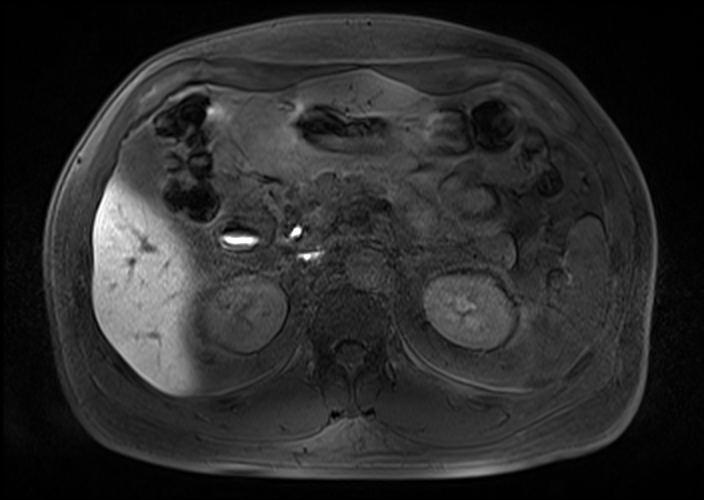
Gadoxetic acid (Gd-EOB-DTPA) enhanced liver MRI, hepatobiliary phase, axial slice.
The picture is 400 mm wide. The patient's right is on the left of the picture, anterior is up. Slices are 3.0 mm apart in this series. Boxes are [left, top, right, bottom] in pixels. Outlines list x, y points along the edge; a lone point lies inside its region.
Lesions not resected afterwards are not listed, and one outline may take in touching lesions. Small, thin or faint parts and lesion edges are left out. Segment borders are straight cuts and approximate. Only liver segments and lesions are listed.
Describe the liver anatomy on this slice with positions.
Segment V occupies [92, 172, 189, 331]. Segment VI: outline 180,306 185,306 183,341 195,381 187,391 168,393 142,377 104,332.